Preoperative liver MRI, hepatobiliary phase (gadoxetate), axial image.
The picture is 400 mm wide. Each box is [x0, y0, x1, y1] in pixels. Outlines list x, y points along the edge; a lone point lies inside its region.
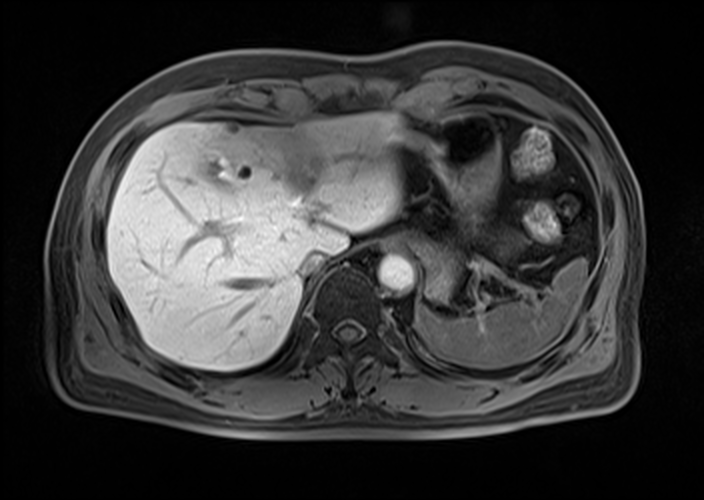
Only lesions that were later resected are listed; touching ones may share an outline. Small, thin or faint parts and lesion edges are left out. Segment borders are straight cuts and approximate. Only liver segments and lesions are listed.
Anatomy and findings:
- Segment I (caudate lobe): outline 316,224 325,224 345,232 349,236 349,245 339,255 328,255 321,251 308,253 302,236 308,228
- Segment II (left lateral section, superior): outline 374,110 399,112 405,118 403,139 391,148 401,176 401,201 397,211 365,233 346,233 337,227 316,223 300,136 294,126 310,120
- Segment IV (left medial section): outline 174,122 297,128 315,210 315,225 296,239 289,231 136,153 146,136
- Segment VII (right posterior section, superior): outline 286,278 301,278 301,297 283,341 267,359 231,371 182,365 152,349 142,339 140,328 122,297 122,292 134,290
- Segment VIII (right anterior section, superior): outline 134,154 181,174 212,194 289,232 296,240 301,238 307,255 297,270 299,275 285,279 120,291 108,273 106,222 120,178
- Hepatic lesion: outline 290,150 309,152 321,164 319,177 313,191 303,197 296,195 282,177 284,158; in segment IV, extending into segment II; longest diameter 28 mm here; hypointense relative to the liver